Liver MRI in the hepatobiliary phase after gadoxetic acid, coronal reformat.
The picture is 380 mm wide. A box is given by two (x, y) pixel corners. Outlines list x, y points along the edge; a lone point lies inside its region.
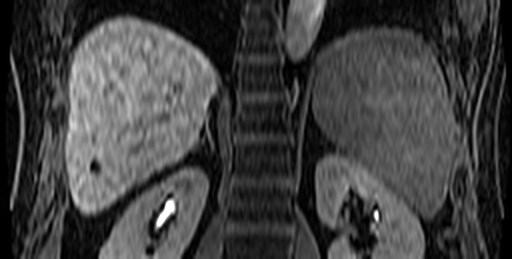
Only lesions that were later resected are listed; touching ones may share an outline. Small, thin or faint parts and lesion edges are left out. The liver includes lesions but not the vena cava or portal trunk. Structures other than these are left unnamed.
{"liver": "(66, 16)-(215, 213)", "spleen": "(314, 28)-(453, 218)"}
This slice passes through no resected lesion.